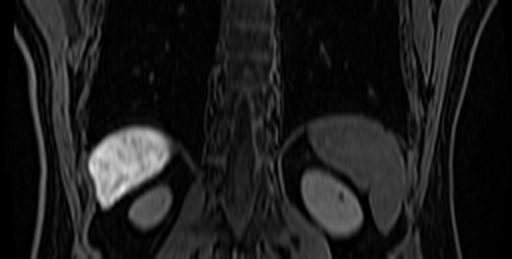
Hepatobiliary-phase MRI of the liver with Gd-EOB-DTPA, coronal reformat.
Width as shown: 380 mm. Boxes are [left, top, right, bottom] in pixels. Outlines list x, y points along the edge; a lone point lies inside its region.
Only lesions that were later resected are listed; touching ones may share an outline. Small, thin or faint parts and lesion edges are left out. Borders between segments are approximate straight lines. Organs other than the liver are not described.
Anatomy and findings:
- S6: outline 97,149 167,150 167,160 156,173 145,177 138,185 131,185 109,205 102,205 90,172 90,159
- S7: outline 122,130 155,130 157,134 161,134 161,136 165,138 167,142 167,149 99,149 98,148 98,146 100,146 102,142 104,142 106,138 110,136 110,134 120,134